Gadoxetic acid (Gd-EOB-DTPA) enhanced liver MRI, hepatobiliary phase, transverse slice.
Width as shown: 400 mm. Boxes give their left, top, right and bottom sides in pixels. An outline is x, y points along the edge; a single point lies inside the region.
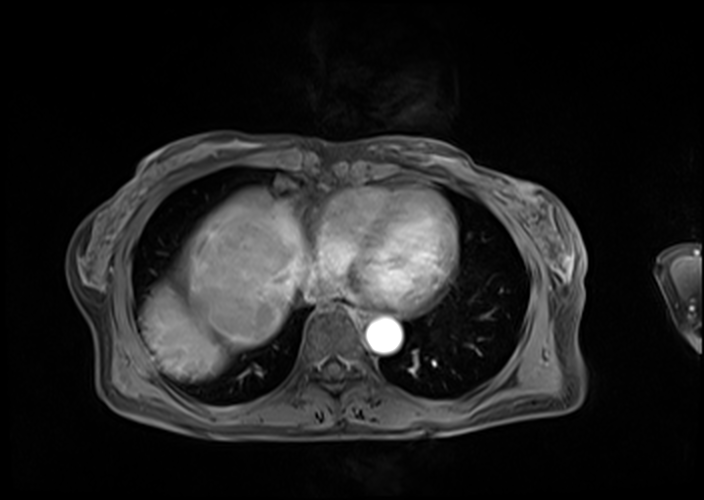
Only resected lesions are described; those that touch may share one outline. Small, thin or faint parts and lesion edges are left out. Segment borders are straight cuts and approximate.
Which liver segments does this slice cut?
Segments VII and VIII.
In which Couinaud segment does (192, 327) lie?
Segment VII (right posterior section, superior).
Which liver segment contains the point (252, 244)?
Segment VIII (right anterior section, superior).
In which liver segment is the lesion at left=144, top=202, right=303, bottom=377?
Segments VII and VIII.
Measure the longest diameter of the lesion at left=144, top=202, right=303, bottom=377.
About 111 mm.
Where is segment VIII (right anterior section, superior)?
Outline (248, 188) (273, 194) (285, 202) (297, 218) (307, 248) (307, 267) (295, 286) (289, 311) (281, 305) (174, 269) (182, 252) (194, 243) (202, 224) (226, 200).